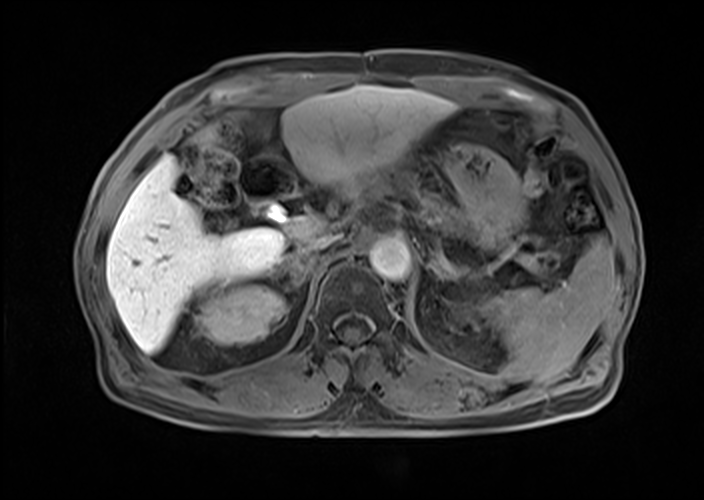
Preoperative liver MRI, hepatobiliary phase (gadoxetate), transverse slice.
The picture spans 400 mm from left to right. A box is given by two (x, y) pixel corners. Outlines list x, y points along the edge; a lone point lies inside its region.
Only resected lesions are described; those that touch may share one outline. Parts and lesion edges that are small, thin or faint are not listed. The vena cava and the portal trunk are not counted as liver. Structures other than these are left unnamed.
The liver is seen at outline (164, 154) (175, 156) (177, 175) (171, 184) (173, 193) (195, 208) (201, 218) (201, 227) (208, 234) (269, 226) (283, 232) (287, 247) (275, 263) (255, 277) (214, 279) (198, 289) (177, 316) (171, 337) (159, 351) (146, 355) (134, 343) (116, 313) (114, 300) (106, 287) (106, 246) (132, 192) and box (282, 84)-(461, 183). The spleen lies at (500, 244)-(607, 363). Back muscle group (paraspinal): box (218, 364)-(331, 413) and box (324, 360)-(349, 389) and point (420, 390).
This slice passes through no resected lesion.